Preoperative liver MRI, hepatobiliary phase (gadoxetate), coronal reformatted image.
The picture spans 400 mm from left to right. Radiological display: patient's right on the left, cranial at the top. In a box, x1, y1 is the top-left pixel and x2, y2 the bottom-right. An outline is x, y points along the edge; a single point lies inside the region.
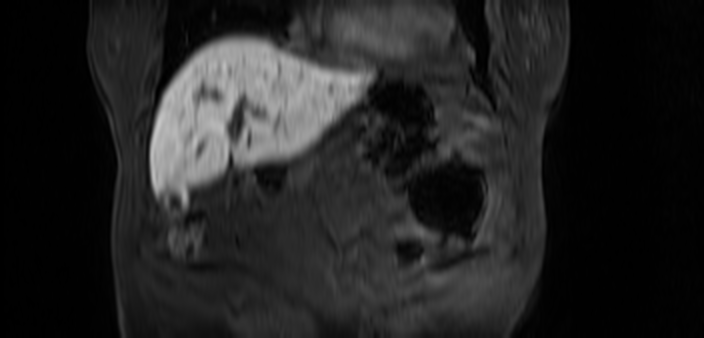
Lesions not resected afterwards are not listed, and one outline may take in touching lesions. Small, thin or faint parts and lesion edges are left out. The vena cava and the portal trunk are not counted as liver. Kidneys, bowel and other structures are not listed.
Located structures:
- Liver: x1=150 y1=37 x2=367 y2=194
This slice passes through no resected lesion.